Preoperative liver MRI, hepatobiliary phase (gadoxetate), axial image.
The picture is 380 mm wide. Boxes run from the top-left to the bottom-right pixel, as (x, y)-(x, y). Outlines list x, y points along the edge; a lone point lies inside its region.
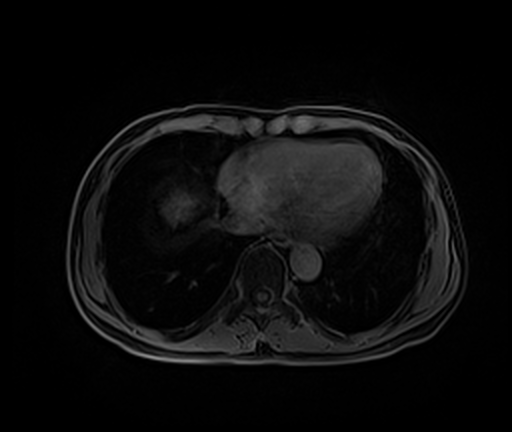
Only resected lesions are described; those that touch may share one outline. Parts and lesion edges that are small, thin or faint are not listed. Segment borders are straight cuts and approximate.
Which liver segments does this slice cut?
Segment 8.
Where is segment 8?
(178, 208).